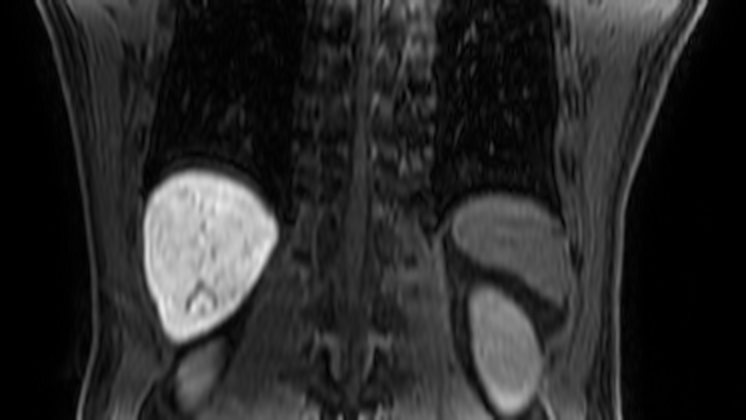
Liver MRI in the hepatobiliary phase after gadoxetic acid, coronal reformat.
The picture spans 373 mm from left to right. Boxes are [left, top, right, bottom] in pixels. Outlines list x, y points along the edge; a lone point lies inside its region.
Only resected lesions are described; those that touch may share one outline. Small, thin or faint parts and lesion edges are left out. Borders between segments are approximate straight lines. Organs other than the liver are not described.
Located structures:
- Segment VI: (200, 266)
- Segment VII: (196, 190)
No resected lesion lies on this slice.